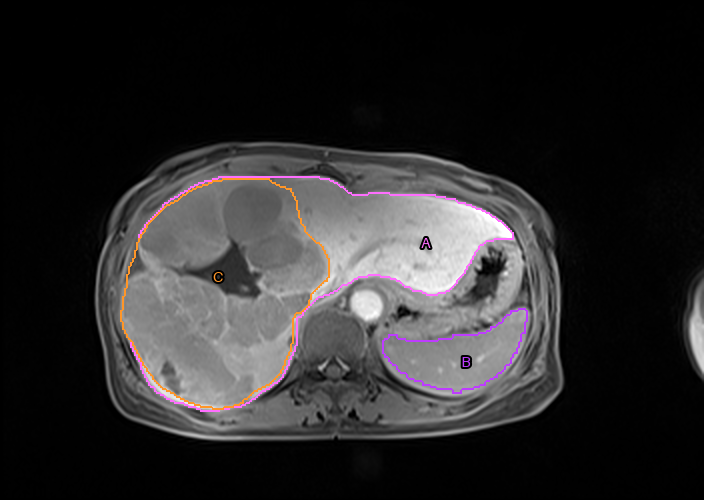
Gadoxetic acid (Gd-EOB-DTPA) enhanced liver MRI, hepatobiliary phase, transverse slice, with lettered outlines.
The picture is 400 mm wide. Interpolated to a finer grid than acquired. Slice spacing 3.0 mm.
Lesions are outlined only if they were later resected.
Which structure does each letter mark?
A: liver
B: spleen
C: liver lesion (later resected)